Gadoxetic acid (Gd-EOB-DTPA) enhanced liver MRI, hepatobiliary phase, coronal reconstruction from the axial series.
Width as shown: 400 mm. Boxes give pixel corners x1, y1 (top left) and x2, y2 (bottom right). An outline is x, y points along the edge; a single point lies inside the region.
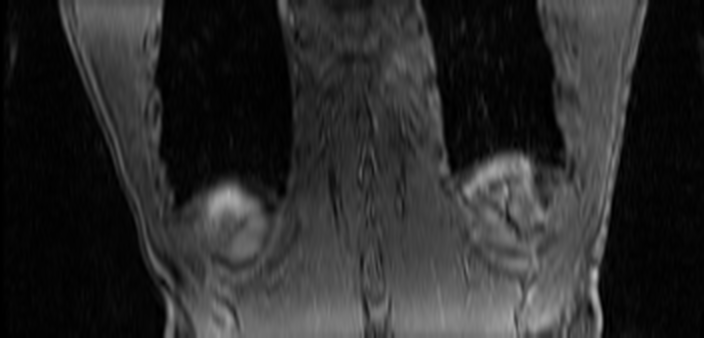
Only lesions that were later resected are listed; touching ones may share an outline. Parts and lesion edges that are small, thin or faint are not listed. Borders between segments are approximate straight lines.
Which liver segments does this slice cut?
Segment 6.